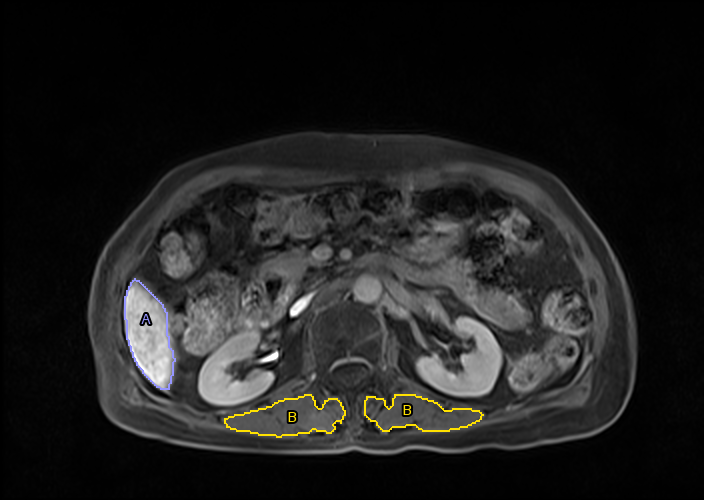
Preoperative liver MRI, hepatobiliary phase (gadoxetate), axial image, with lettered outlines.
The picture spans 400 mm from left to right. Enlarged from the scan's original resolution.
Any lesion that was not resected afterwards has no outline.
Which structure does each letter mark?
A: liver
B: paraspinal muscle group (erector spinae)